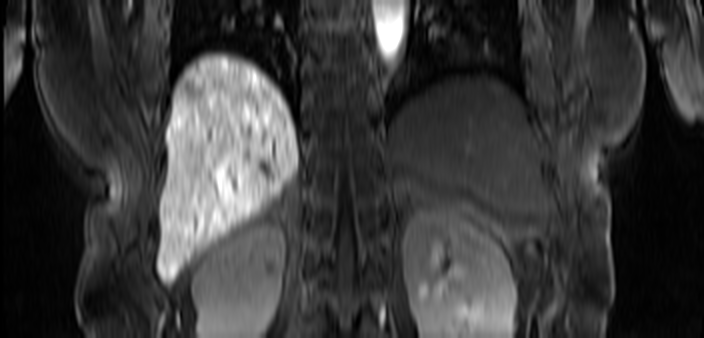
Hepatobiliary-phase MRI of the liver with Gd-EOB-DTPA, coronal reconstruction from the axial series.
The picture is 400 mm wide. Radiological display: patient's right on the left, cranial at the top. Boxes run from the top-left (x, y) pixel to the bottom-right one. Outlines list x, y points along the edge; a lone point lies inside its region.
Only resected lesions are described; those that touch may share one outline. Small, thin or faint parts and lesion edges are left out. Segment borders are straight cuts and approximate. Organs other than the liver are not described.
Segment 6 is seen at outline 168,164 297,164 299,172 283,186 278,200 248,221 231,226 207,252 185,263 175,283 166,289 156,273 156,260 158,196. Segment 7 occupies (166, 53) to (299, 163).
No resected lesion lies on this slice.